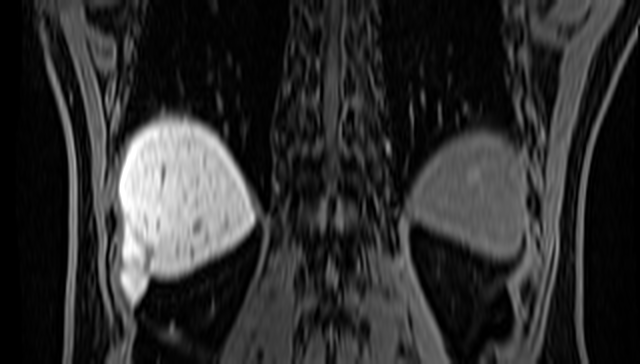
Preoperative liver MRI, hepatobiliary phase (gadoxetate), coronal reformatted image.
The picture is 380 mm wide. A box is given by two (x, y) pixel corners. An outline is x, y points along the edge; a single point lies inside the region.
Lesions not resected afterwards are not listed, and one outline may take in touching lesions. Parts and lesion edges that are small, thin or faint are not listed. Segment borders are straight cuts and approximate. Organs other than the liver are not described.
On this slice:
- Segment 6: (122, 207)-(253, 302)
- Segment 7: (120, 116)-(249, 207)